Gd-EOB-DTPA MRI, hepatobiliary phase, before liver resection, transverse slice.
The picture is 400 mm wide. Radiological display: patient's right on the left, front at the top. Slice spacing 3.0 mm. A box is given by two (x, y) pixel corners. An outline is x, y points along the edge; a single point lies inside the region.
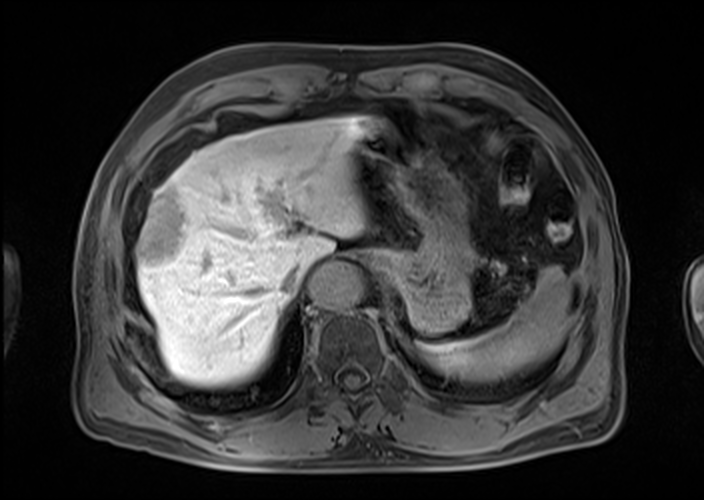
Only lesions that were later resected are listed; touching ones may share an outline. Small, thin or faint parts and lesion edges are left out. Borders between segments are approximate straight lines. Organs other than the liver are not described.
S1 occupies outline (296, 232) (323, 234) (333, 240) (335, 247) (331, 253) (314, 261) (307, 269) (292, 267) (280, 251) (280, 242) (288, 234). S3 occupies outline (324, 118) (365, 118) (371, 124) (349, 152) (353, 187) (363, 210) (363, 227) (351, 237) (332, 237) (310, 231) (298, 217) (282, 124). S4 occupies outline (272, 126) (283, 126) (297, 208) (297, 215) (289, 207) (283, 208) (285, 237) (279, 245) (152, 203) (154, 192) (163, 188) (194, 152) (224, 138). S7 is seen at outline (268, 290) (281, 290) (285, 303) (277, 314) (267, 355) (257, 369) (237, 381) (215, 385) (186, 381) (170, 369) (162, 353) (158, 324) (150, 312). S8: outline (150, 204) (275, 244) (291, 269) (281, 280) (279, 289) (150, 311) (140, 291) (136, 257) (136, 240) (146, 223). Lesion: outline (168, 184) (179, 186) (183, 192) (185, 243) (175, 259) (148, 267) (136, 257) (136, 240) (152, 211) (156, 194), located in S8, extending into S4, measuring 50 mm on this slice, darker than the surrounding parenchyma.